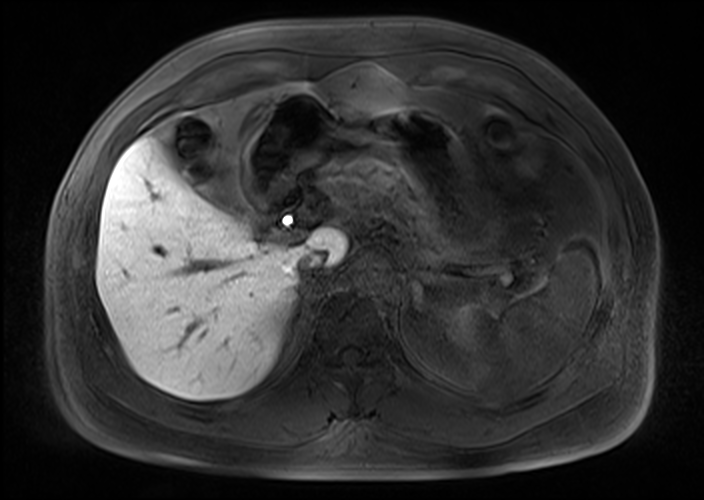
Gadoxetic acid (Gd-EOB-DTPA) enhanced liver MRI, hepatobiliary phase, axial image.
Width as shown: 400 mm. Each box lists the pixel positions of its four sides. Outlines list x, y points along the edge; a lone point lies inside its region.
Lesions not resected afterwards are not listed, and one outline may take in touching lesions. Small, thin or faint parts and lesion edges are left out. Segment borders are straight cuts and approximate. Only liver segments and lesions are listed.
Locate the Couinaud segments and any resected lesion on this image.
S1 lies at (329, 238). S5 lies at (160, 246). S6 is seen at (217, 348).
No resected lesion lies on this slice.